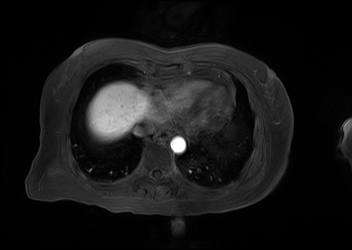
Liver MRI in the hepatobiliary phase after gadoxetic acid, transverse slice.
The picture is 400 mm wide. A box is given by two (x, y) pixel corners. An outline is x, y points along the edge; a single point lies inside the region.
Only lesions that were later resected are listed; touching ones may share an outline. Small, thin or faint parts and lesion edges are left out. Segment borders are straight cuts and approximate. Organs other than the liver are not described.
Segment IV (left medial section) is seen at (126, 98). Segment VIII (right anterior section, superior) is seen at (107, 122).